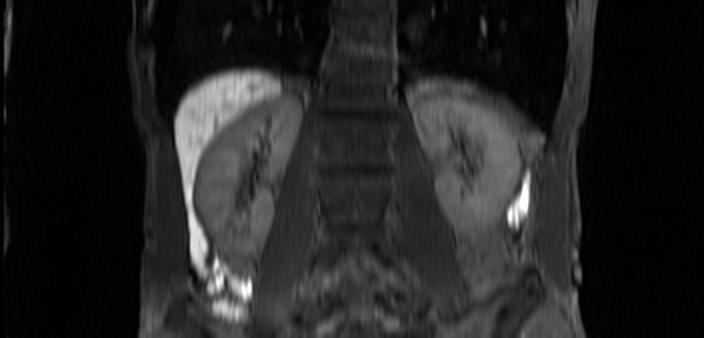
Hepatobiliary-phase MRI of the liver with Gd-EOB-DTPA, coronal reformat.
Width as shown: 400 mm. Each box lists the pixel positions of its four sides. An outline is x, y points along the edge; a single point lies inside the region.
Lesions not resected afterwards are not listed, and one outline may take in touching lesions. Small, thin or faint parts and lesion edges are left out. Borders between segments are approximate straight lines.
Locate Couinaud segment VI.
Outline (176, 127) (217, 127) (217, 130) (211, 133) (193, 175) (190, 200) (186, 199) (186, 191) (182, 183) (182, 165) (176, 146) and outline (189, 206) (191, 207) (197, 225) (201, 228) (203, 236) (207, 244) (207, 252) (205, 254) (205, 262) (204, 263) (195, 263) (192, 257) (192, 254) (190, 252) (190, 212) (188, 209).
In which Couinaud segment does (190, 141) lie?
Couinaud segment VI.
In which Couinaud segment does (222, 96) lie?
Couinaud segment VII.
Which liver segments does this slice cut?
Couinaud segments VI and VII.
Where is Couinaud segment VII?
Outline (233, 69) (256, 69) (259, 74) (270, 74) (273, 79) (278, 79) (279, 98) (253, 99) (250, 105) (245, 105) (231, 120) (223, 120) (220, 126) (174, 125) (184, 96) (194, 85) (202, 85) (211, 74) (230, 74).